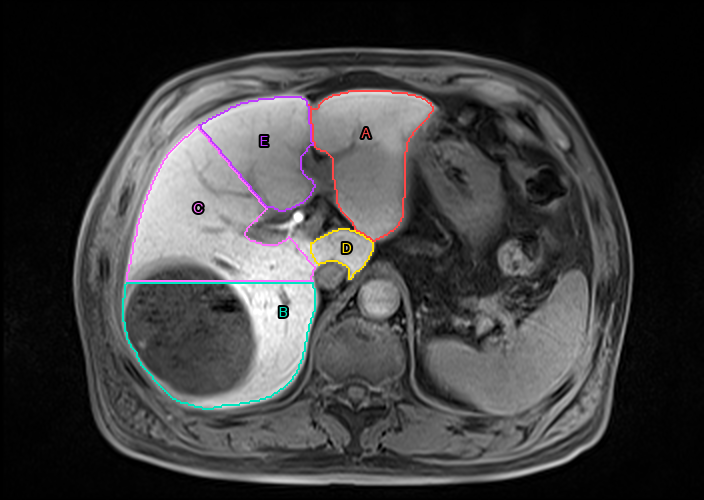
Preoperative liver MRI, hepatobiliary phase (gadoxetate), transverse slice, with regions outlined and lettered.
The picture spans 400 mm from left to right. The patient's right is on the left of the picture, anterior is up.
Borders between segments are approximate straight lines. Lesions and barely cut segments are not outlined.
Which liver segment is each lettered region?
A: segment III
B: segment VI
C: segment V
D: segment I
E: segment IV